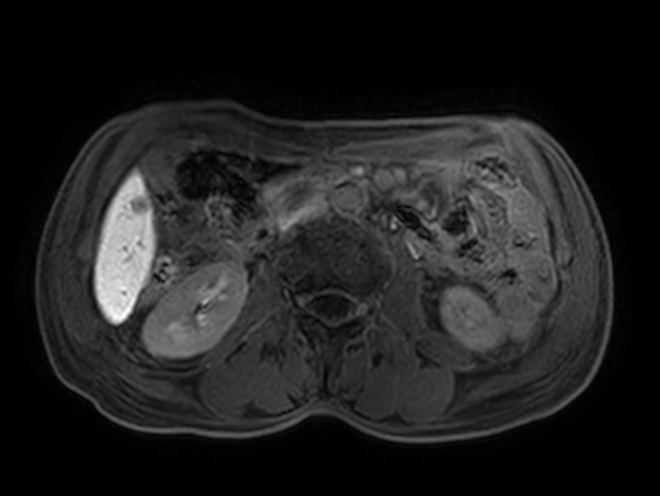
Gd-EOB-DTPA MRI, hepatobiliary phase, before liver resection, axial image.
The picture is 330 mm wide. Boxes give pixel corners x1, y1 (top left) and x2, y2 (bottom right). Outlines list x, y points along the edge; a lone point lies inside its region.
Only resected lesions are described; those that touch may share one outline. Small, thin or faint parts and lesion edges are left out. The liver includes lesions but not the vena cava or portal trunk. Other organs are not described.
{"liver": "outline 134,174 139,176 149,198 151,259 129,313 121,321 112,321 98,301 96,264 112,202", "right paraspinal muscle group (erector spinae)": "outline 254,336 261,338 260,360 269,356 283,362 290,350 309,350 313,377 299,395 285,396 291,404 287,409 270,411 244,401 241,415 226,419 202,397 202,380 212,366 235,358", "left paraspinal muscle group (erector spinae)": "outline 356,350 371,356 374,372 380,362 393,360 398,354 413,356 422,368 447,372 455,384 453,401 443,413 429,419 410,419 401,413 378,417 362,411 342,383 344,362", "focal liver lesion": "outline 136,194 145,194 149,198 149,209 145,213 136,213 132,209 132,198; longest diameter 11 mm here; hypointense relative to the liver"}